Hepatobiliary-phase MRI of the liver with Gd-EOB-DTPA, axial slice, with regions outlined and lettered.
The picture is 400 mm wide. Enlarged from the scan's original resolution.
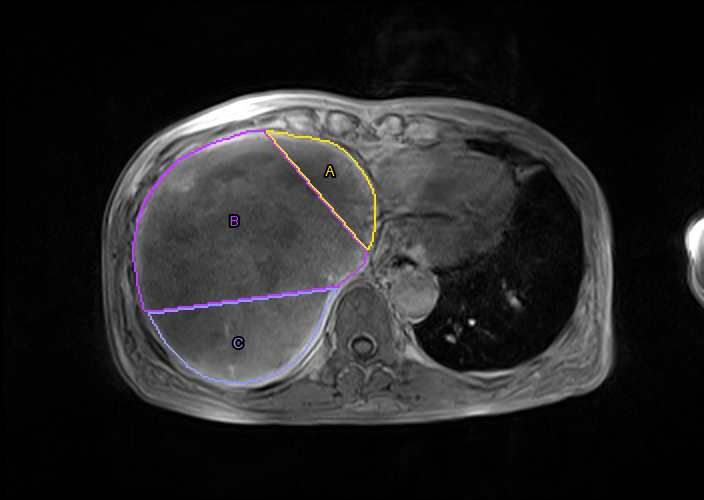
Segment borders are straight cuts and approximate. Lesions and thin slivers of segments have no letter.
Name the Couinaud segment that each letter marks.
A: segment IV (left medial section)
B: segment VIII (right anterior section, superior)
C: segment VII (right posterior section, superior)